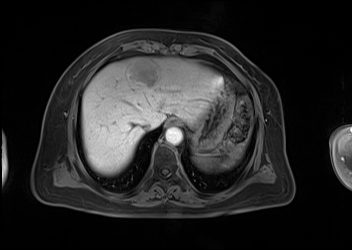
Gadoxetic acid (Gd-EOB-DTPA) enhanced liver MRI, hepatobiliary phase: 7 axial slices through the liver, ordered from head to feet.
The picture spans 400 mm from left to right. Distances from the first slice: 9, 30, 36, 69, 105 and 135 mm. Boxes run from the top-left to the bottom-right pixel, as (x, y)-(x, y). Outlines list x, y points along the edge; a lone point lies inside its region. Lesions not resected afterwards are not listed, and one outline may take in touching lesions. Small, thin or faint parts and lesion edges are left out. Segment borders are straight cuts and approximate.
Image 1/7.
Shows segments I, II, IV, VII and VIII. Liver lesion at (126, 59)-(157, 87), in segment IV, extending into segment II, measuring 37 mm on this slice, hypointense to the surrounding liver.
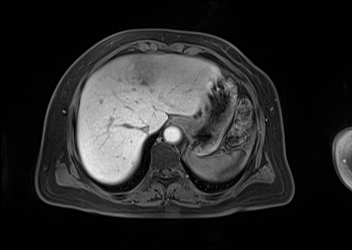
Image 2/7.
Shows segments I, II, IV, VII and VIII. Liver lesion at (126, 56)-(158, 87), in segment IV, partly also segment II, 39 mm across on this slice.
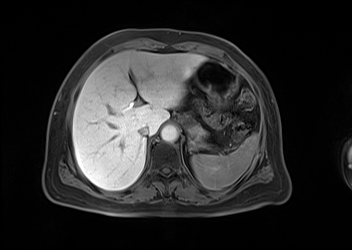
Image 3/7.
Shows segments I, III, IV, VII and VIII.
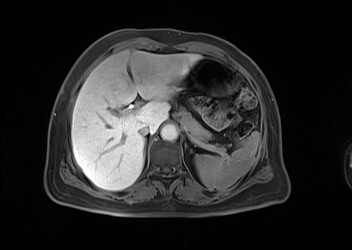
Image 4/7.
Shows segments I, III, IV, VII and VIII.
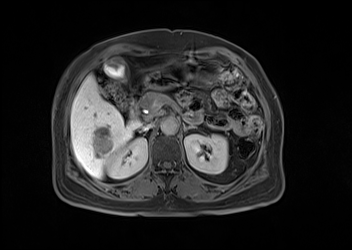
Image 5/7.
Shows segments V and VI.
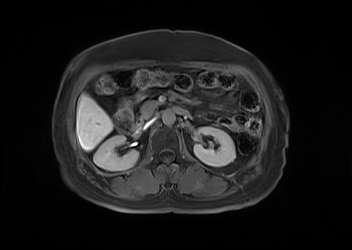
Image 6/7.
Shows the liver.
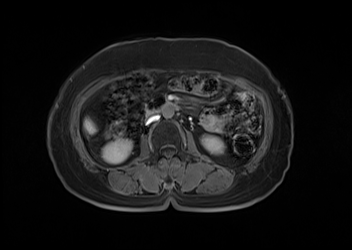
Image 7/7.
Shows the liver.
Overall: liver lesion in segment IV, extending into segment II, up to 40 mm across; later resected. Histology of the resected specimen: hepatocellular carcinoma.